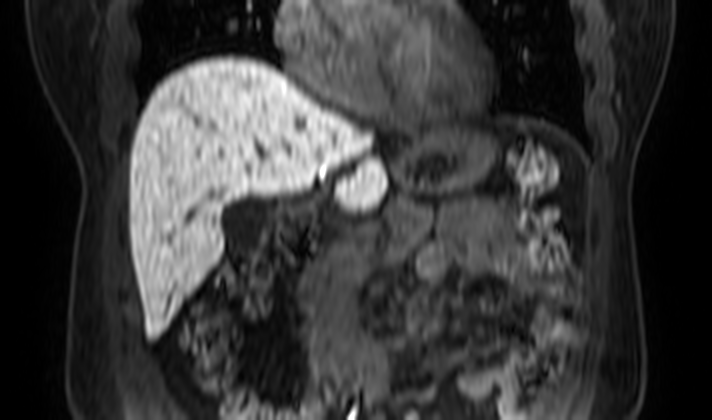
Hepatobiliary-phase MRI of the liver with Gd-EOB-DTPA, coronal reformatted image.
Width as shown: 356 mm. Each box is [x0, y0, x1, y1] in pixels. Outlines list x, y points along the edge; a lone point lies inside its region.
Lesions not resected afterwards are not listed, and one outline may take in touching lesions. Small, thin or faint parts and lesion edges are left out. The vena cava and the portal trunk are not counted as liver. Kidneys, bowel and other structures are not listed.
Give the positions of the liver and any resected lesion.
The liver lies at outline 215,56 244,56 264,64 325,112 332,112 357,132 366,132 371,142 360,155 325,167 306,187 251,191 225,203 219,217 223,233 221,254 183,297 163,330 158,335 149,335 130,238 132,145 142,113 156,89 189,64 and outline 367,156 379,161 387,181 385,190 372,207 359,207 351,211 338,202 336,185 339,180 352,176.